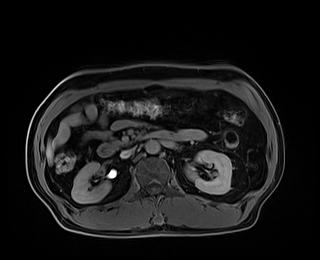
Preoperative liver MRI, hepatobiliary phase (gadoxetate), axial image.
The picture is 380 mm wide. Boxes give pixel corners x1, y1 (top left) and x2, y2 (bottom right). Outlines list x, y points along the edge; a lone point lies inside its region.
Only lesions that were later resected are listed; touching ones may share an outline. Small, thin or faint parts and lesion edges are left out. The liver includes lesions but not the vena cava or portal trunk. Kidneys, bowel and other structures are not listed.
{"liver": "(49, 152)", "right paraspinal musculature": "outline 136,200 138,202 142,200 146,201 151,205 153,210 153,217 147,222 145,227 94,227 81,221 80,216 84,211 108,212 126,204 132,203", "left paraspinal musculature": "outline 185,197 192,197 204,206 211,208 216,208 221,204 229,205 235,210 239,210 240,215 234,222 219,226 181,225 175,227 166,224 164,219 159,217 158,214 159,202 167,198"}